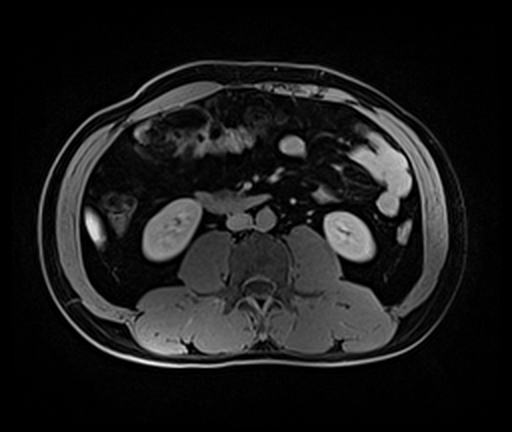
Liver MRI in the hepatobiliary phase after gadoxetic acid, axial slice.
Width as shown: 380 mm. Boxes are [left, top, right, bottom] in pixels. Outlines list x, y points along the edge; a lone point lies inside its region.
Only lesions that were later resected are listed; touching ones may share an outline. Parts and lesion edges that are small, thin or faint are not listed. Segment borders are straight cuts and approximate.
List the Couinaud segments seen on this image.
Couinaud segment VI.